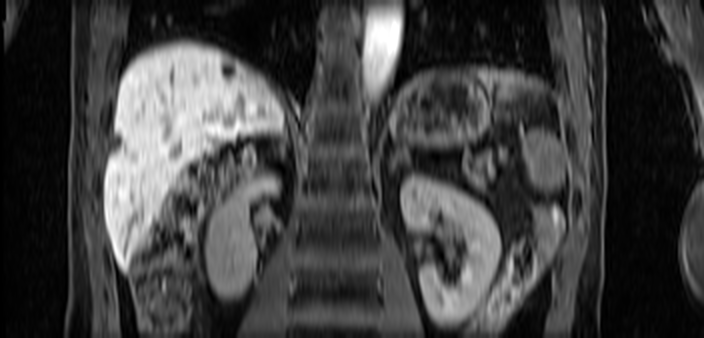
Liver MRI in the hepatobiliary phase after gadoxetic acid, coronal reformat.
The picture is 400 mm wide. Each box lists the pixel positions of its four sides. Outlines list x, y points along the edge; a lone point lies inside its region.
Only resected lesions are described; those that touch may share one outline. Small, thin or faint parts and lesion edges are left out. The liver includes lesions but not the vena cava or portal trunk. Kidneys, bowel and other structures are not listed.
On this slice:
- Liver: outline (163, 42) (208, 42) (229, 58) (242, 58) (249, 69) (263, 75) (277, 96) (279, 109) (285, 112) (285, 130) (257, 131) (254, 136) (239, 136) (236, 142) (220, 142) (185, 163) (149, 228) (147, 246) (133, 254) (131, 267) (121, 274) (102, 204) (114, 112) (128, 64) (139, 53) (160, 48)
- Spleen: left=522, top=132, right=563, bottom=184
No resected lesion lies on this slice.